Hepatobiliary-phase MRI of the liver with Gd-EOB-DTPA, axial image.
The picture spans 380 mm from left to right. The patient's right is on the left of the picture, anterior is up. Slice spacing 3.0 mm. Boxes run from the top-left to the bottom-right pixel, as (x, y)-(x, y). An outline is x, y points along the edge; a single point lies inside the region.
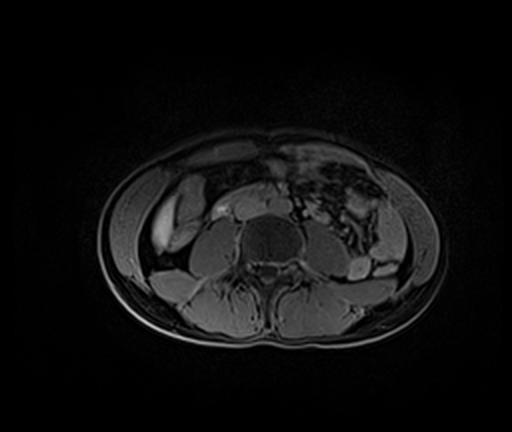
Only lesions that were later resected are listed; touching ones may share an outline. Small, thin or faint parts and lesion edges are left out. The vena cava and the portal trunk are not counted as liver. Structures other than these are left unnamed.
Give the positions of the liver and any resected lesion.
The liver is seen at outline (170, 200) (173, 202) (173, 213) (171, 214) (171, 227) (169, 228) (169, 235) (167, 236) (167, 241) (165, 243) (158, 243) (154, 237) (154, 228) (156, 227) (156, 222) (158, 221) (158, 216) (160, 215) (162, 208).
No lesion that was later resected is cut by this slice.